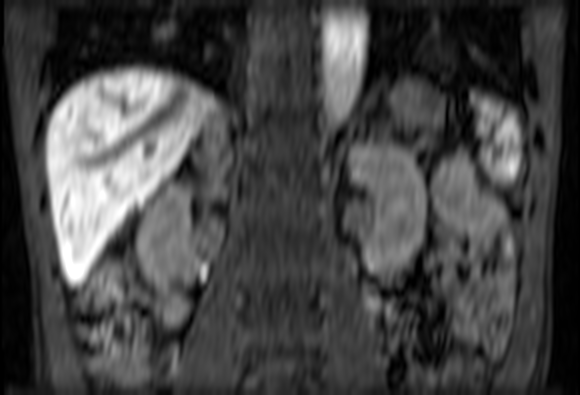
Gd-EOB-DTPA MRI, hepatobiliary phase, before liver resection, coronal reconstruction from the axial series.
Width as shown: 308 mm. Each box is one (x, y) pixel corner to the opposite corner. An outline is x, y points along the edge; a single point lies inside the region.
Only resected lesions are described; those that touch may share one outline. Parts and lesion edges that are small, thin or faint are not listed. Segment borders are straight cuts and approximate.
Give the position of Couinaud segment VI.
Outline 53,164 175,165 175,169 159,179 142,203 131,205 111,235 105,238 85,274 78,282 71,282 60,255 52,209 48,165.
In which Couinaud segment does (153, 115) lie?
Couinaud segment VII.
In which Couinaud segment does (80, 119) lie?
Couinaud segment VIII.
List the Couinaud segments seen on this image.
Couinaud segments VI, VII and VIII.